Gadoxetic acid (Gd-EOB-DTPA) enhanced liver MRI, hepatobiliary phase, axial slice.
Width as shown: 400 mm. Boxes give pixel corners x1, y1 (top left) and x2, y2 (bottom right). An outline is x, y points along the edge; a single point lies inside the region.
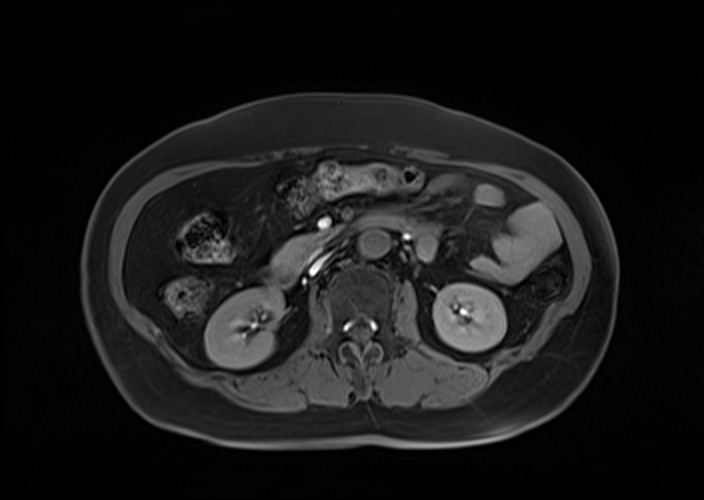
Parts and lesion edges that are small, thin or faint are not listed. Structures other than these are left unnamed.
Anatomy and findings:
- Right paraspinal muscle group (erector spinae): x1=240 y1=356 x2=353 y2=409
- Left paraspinal muscle group (erector spinae): x1=370 y1=352 x2=483 y2=407